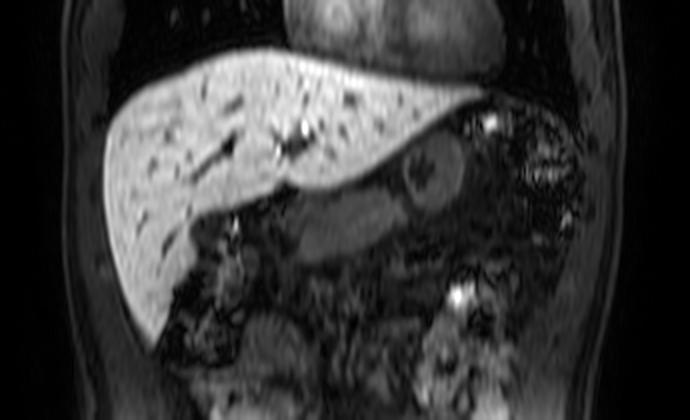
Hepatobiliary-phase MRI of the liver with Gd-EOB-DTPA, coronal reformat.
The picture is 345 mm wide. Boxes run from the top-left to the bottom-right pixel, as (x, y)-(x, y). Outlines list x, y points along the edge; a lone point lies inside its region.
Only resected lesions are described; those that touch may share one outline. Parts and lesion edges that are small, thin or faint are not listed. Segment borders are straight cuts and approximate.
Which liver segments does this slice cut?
Couinaud segments II, III, IV, V and VIII.
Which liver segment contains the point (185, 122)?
Couinaud segment VIII.